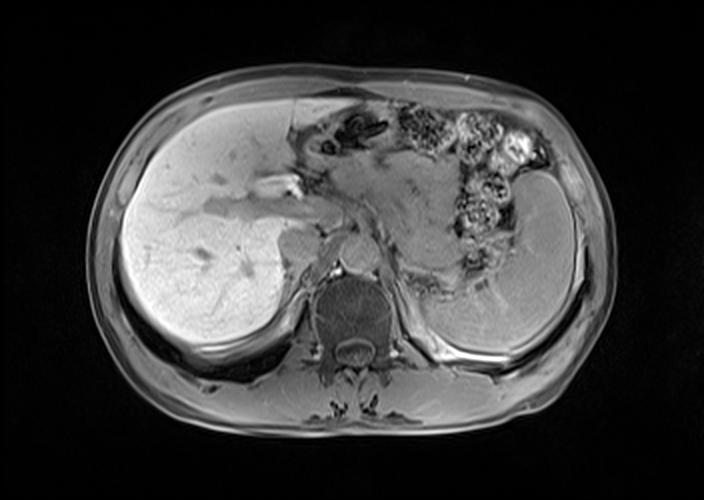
Preoperative liver MRI, hepatobiliary phase (gadoxetate), axial image.
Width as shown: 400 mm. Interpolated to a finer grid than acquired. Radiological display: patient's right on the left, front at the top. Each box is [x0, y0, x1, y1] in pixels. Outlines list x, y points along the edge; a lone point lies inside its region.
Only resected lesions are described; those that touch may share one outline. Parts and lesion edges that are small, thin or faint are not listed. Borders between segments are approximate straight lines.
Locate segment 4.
Outline 268,100 287,100 291,125 285,130 285,143 293,157 285,165 264,169 253,187 180,129 188,122 230,104 257,104.
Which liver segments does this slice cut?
Segments 1, 3, 4, 5 and 6.
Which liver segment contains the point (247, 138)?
Segment 4.
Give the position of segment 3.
Outline 294,98 357,98 357,103 350,103 343,109 332,111 317,123 303,129 296,129 290,121 288,109 288,100.